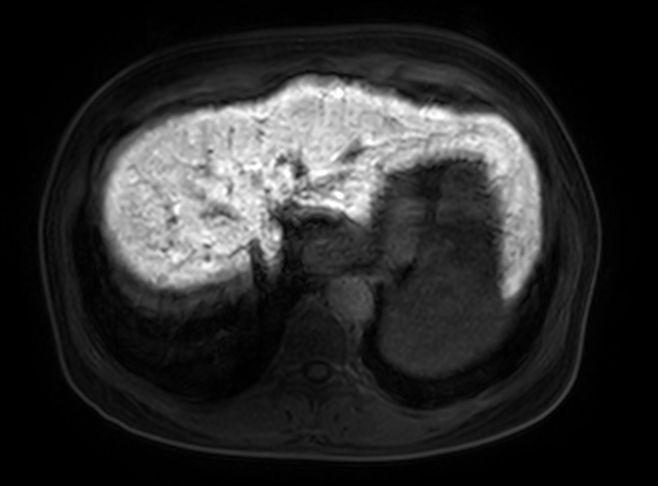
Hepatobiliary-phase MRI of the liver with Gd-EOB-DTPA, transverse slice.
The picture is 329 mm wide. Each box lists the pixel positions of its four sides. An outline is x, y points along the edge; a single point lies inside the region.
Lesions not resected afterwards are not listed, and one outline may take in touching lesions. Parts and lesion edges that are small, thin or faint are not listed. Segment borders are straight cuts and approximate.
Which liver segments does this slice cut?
Couinaud segments I, II, IV, VII and VIII.
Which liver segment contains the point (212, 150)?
Couinaud segment IV.